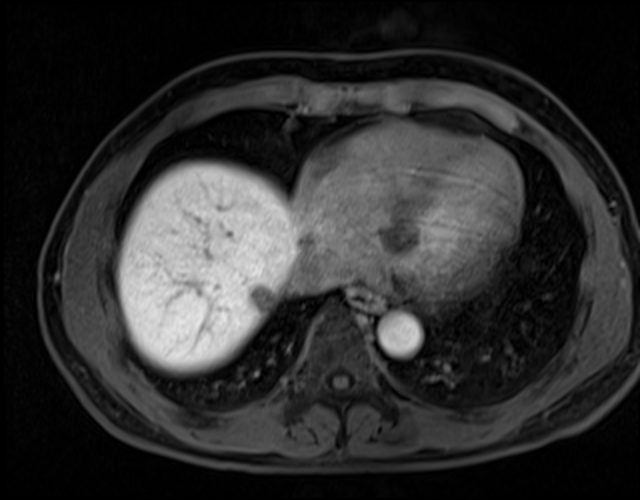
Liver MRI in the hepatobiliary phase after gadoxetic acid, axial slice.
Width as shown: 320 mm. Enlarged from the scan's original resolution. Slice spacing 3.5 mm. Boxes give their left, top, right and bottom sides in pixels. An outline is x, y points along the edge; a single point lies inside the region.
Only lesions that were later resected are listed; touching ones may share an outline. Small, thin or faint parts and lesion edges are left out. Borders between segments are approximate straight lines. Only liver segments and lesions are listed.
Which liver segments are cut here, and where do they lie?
Segment 4 is seen at outline (186, 166) (217, 166) (237, 170) (238, 174) (255, 182) (275, 204) (281, 216) (287, 247) (283, 251) (276, 249) (259, 231) (182, 181) (176, 172). Segment 7: outline (122, 286) (265, 286) (279, 288) (279, 299) (237, 347) (197, 369) (180, 369) (158, 361) (136, 337) (124, 309). Segment 8 is seen at outline (172, 174) (285, 254) (279, 287) (120, 283) (120, 256) (134, 218) (158, 182). Focal liver lesion: outline (256, 284) (271, 286) (275, 290) (275, 293) (279, 294) (279, 299) (275, 307) (260, 313) (250, 303) (248, 292) (250, 288), located in segment 7, longest diameter 16 mm here, hypointense relative to the liver.